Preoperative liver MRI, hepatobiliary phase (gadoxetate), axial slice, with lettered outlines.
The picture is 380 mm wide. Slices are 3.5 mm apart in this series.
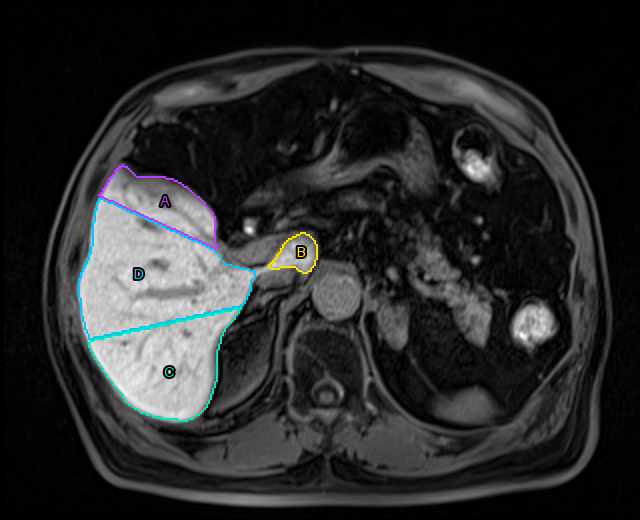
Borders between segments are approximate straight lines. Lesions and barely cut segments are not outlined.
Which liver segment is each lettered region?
A: segment IV
B: segment I
C: segment VI
D: segment V